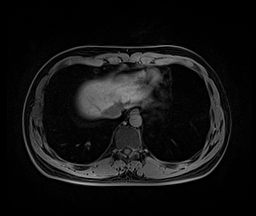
Hepatobiliary-phase MRI of the liver with Gd-EOB-DTPA: 8 axial images, cranial to caudal.
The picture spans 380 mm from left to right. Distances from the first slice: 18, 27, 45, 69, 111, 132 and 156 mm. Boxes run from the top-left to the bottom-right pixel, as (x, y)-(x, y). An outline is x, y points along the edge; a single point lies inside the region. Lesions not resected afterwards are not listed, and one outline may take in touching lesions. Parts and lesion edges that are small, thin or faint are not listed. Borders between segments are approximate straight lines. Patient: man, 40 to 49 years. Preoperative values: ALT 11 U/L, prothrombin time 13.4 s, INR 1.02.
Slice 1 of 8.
Shows segments II, IV, VII and VIII.
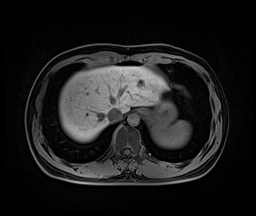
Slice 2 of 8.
Shows segments I, II, IV, VII and VIII. Liver lesion at (137, 80)-(144, 87), located in segment II, longest diameter 14 mm here, darker than the surrounding parenchyma.
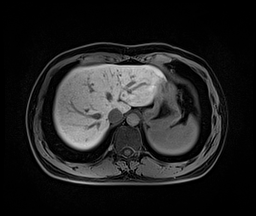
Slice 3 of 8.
Shows segments I, II, IV, VII and VIII.
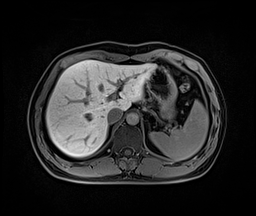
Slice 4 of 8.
Shows segments I, III, IV, VII and VIII.
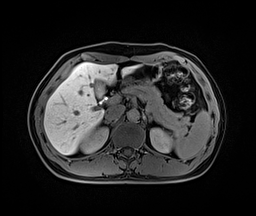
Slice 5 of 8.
Shows segments III, IV, V and VI.
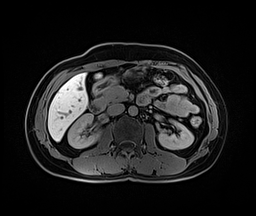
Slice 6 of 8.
Shows segments V and VI.
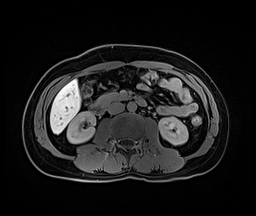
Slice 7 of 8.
Shows the liver.
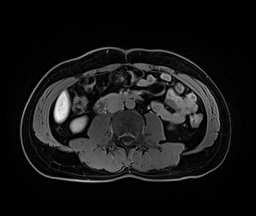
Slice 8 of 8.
Shows the liver.
Overall: liver lesion in segment II, up to 14 mm across; later resected. Pathology after resection: hepatocellular carcinoma following interventional therapy. Pathology of the surrounding liver: fibrosis or cirrhosis.
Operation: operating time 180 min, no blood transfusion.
Outcome: no grade B/C post-hepatectomy liver failure.